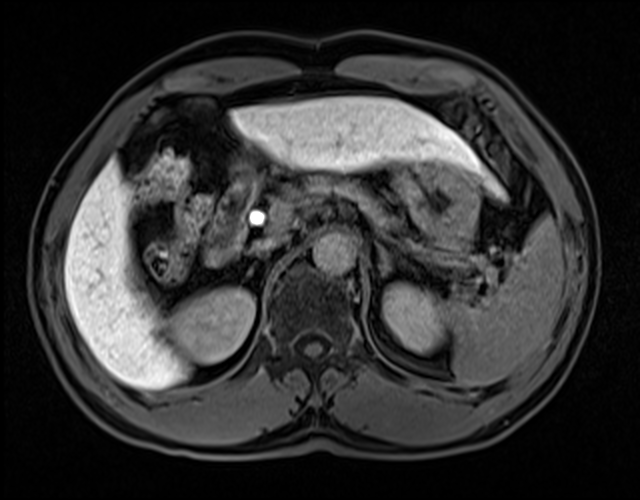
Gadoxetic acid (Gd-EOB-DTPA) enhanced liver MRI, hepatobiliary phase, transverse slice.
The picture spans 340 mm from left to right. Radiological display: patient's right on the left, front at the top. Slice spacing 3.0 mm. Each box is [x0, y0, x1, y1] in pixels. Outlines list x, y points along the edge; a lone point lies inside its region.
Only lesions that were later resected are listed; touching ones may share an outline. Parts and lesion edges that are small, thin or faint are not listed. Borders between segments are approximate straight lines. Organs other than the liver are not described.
S3 lies at (348, 132). S5 lies at (99, 237). S6 is seen at (118, 327).
No lesion that was later resected is cut by this slice.